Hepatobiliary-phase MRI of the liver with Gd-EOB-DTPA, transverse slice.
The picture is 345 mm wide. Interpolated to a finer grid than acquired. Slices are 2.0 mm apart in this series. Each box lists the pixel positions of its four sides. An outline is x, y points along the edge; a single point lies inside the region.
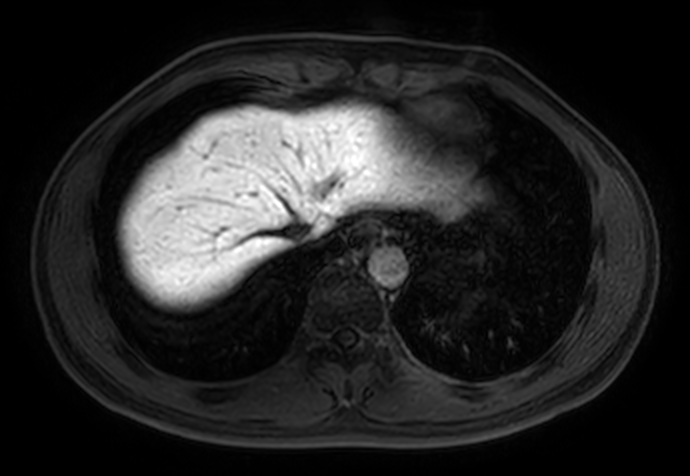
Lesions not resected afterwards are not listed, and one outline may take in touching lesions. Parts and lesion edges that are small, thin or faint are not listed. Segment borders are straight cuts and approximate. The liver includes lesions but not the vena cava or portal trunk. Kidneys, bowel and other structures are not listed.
Anatomy and findings:
- Liver: outline (248, 106) (286, 114) (344, 106) (385, 112) (463, 176) (469, 188) (467, 207) (444, 215) (425, 203) (366, 203) (334, 215) (331, 225) (316, 233) (306, 216) (284, 201) (287, 219) (251, 234) (277, 238) (281, 247) (256, 259) (229, 287) (203, 301) (160, 301) (130, 269) (122, 239) (126, 206) (146, 170) (202, 120)
No lesion that was later resected is cut by this slice.